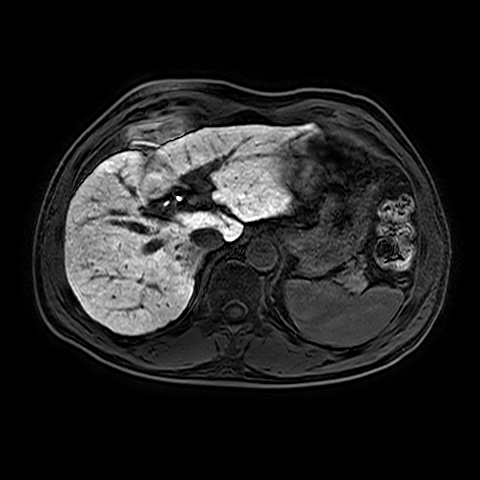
Hepatobiliary-phase MRI of the liver with Gd-EOB-DTPA, axial slice.
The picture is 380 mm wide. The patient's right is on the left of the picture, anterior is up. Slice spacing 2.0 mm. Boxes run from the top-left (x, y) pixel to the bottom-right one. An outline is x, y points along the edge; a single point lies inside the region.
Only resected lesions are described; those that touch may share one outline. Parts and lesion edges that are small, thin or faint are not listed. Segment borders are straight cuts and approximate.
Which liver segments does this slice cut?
Segments 1, 3, 4, 5 and 6.
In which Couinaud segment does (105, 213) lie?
Segment 5.
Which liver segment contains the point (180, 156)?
Segment 4.
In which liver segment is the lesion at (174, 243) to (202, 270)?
Segment 6.
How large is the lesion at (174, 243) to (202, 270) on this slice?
About 25 mm.
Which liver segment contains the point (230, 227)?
Segment 1.